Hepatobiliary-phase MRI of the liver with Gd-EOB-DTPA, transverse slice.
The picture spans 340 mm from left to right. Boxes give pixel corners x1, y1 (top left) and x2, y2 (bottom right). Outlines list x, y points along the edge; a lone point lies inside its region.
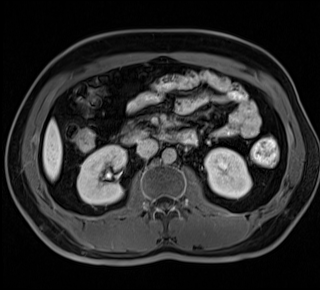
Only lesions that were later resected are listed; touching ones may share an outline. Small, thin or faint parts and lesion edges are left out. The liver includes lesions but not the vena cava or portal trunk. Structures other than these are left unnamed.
Liver: x1=44 y1=121 x2=61 y2=178. The right paraspinal muscle group (erector spinae) lies at x1=82 y1=217 x2=161 y2=251. The left paraspinal muscle group (erector spinae) occupies x1=170 y1=213 x2=247 y2=249.
No lesion that was later resected is cut by this slice.